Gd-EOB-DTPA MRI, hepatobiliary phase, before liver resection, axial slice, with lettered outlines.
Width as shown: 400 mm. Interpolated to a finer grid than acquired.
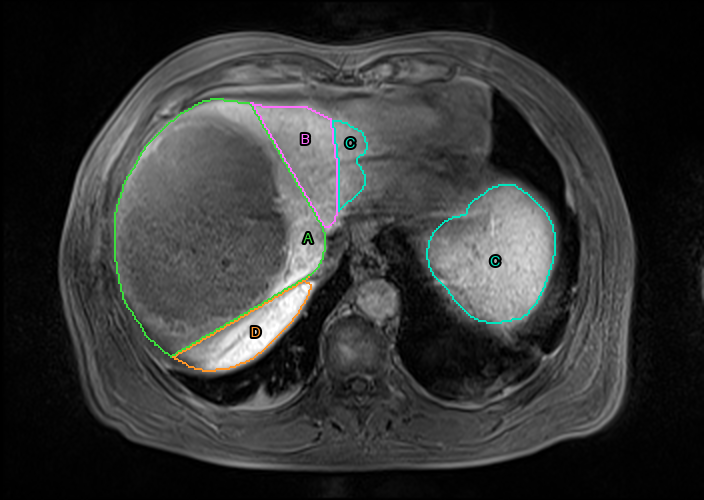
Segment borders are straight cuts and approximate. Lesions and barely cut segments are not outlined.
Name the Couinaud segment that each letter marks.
A: segment VIII
B: segment IV
C: segment II
D: segment VII